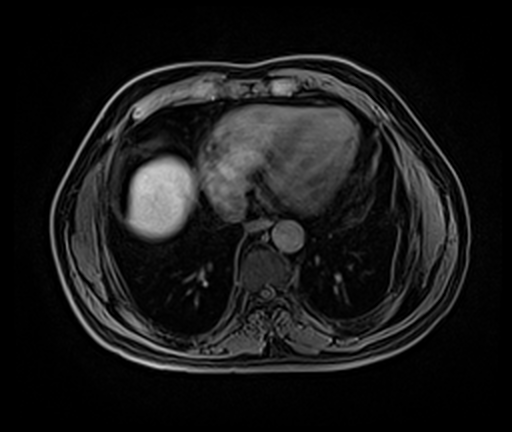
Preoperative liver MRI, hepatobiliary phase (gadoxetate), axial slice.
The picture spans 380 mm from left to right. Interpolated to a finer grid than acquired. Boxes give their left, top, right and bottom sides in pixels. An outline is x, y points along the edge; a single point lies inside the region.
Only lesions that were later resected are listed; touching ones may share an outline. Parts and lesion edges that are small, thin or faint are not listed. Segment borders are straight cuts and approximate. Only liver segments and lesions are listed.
{"S4": "(170, 171)", "S8": "(155, 208)"}
No resected lesion lies on this slice.